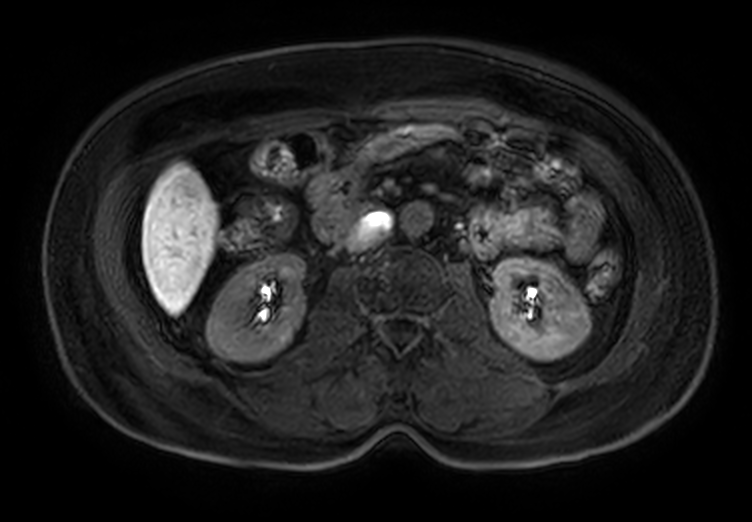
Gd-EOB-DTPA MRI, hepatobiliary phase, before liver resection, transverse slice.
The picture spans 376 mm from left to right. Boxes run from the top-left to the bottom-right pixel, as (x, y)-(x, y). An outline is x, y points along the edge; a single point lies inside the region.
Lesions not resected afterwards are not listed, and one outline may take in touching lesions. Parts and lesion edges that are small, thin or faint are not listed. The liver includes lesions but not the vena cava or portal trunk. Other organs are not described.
Anatomy and findings:
- Liver: outline (176, 166) (193, 170) (205, 184) (215, 206) (215, 227) (203, 275) (189, 301) (172, 313) (156, 297) (150, 283) (142, 234) (150, 196) (156, 184)
- Right paraspinal musculature: outline (348, 352) (357, 352) (352, 380) (360, 377) (364, 360) (379, 362) (389, 374) (375, 419) (355, 431) (338, 431) (329, 419) (321, 420) (327, 430) (321, 435) (280, 431) (242, 397) (262, 376) (309, 376)
- Left paraspinal musculature: outline (444, 352) (486, 370) (523, 374) (541, 382) (549, 394) (543, 413) (507, 431) (479, 433) (476, 428) (498, 417) (495, 411) (487, 417) (474, 415) (459, 429) (426, 419) (410, 374) (416, 366) (437, 362)